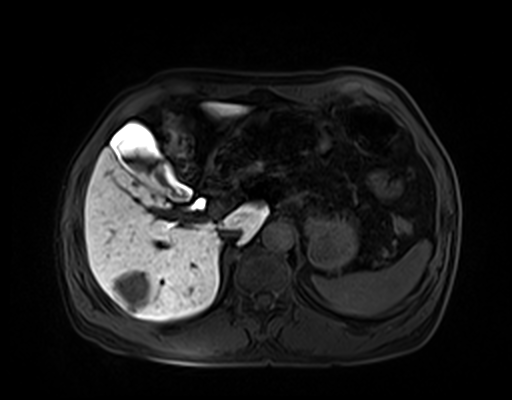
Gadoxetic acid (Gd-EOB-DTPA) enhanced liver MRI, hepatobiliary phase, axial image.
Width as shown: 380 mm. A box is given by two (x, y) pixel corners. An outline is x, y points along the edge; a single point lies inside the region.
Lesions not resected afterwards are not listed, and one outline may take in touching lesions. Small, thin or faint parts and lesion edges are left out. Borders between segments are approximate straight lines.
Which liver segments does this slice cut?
Segments I, III, V and VI.
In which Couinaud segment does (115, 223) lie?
Segment V (right anterior section, inferior).
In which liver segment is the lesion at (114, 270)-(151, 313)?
Segment VI.